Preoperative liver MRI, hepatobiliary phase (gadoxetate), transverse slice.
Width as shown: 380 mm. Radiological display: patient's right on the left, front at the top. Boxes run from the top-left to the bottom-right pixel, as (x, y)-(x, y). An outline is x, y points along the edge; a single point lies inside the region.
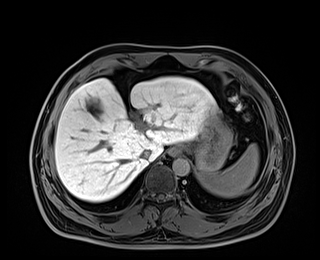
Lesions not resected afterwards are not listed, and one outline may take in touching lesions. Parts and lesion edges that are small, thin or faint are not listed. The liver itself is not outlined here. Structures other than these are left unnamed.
The spleen occupies outline (253, 145) (256, 148) (256, 169) (250, 182) (242, 190) (232, 194) (222, 194) (211, 189) (202, 180) (202, 175) (217, 177) (229, 171) (243, 158).